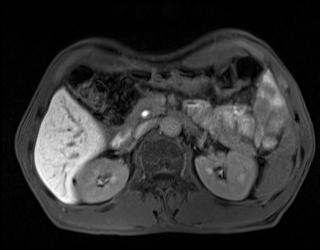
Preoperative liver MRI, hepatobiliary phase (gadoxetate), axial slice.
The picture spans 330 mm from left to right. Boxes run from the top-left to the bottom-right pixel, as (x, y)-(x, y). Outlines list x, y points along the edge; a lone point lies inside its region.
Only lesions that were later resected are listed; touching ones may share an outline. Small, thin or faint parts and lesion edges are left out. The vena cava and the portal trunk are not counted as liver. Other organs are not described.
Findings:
- Liver: (33, 87)-(105, 203)
- Spleen: (256, 153)-(291, 198)
- Right back muscle group (paraspinal): (131, 211)
- Left back muscle group (paraspinal): (197, 208)